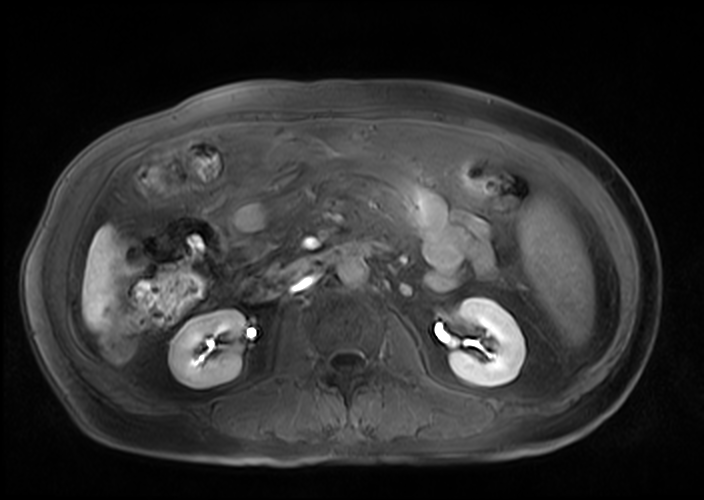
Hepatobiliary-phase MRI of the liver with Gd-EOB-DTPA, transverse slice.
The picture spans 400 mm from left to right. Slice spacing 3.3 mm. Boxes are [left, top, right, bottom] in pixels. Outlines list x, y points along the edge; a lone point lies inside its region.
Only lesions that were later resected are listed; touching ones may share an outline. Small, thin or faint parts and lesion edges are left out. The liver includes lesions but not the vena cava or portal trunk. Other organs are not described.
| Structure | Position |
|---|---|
| liver | [80, 226, 113, 329] |
| spleen | [520, 196, 595, 341] |
| right back muscle group (paraspinal) | [210, 386, 341, 441] |
| left back muscle group (paraspinal) | (393, 411) |
No resected lesion lies on this slice.